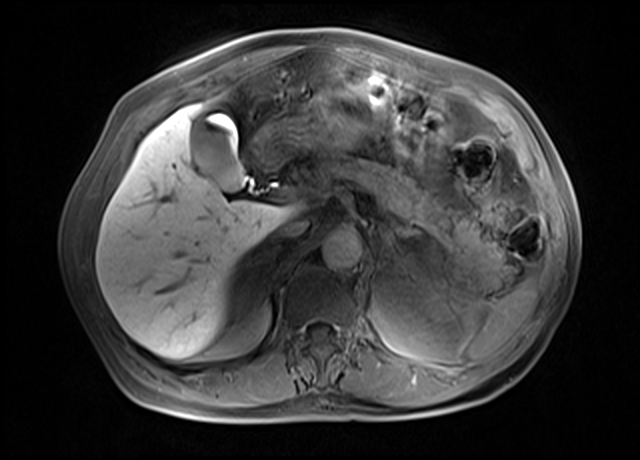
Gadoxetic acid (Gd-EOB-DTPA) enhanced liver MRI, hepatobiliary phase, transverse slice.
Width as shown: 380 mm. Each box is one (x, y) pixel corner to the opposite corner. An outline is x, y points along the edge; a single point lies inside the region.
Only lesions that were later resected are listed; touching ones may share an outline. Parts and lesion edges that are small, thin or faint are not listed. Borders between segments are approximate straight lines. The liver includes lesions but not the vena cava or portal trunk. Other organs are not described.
The liver occupies outline 190,106 197,108 189,118 189,161 193,171 209,180 228,202 243,200 289,210 289,213 235,260 225,282 223,317 213,337 191,355 166,357 136,341 116,319 98,281 96,248 106,208 130,169 140,144 160,124. The spleen occupies outline 526,278 535,280 535,301 527,319 499,349 481,359 468,359 466,350 474,341 474,334 480,333 492,304 499,302.
No resected lesion lies on this slice.